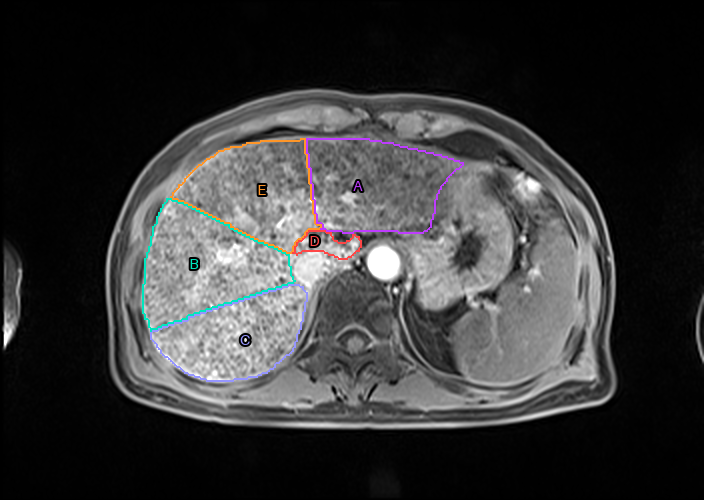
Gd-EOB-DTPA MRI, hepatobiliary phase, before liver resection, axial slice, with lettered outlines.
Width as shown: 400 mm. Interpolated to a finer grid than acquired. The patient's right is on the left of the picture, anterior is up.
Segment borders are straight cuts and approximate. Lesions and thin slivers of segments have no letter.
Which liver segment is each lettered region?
A: S2
B: S8
C: S7
D: S1
E: S4